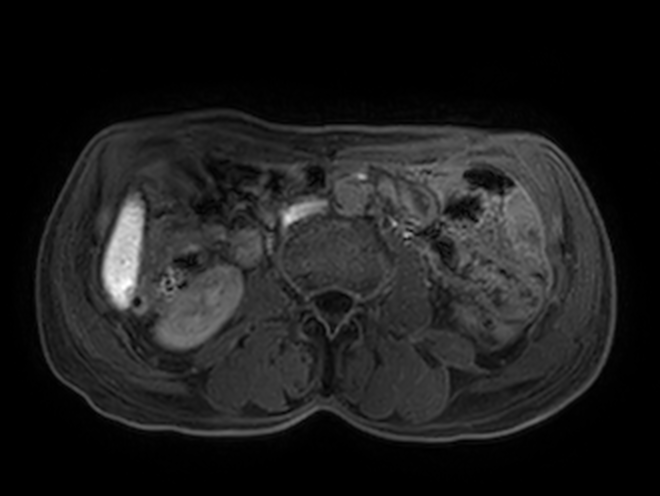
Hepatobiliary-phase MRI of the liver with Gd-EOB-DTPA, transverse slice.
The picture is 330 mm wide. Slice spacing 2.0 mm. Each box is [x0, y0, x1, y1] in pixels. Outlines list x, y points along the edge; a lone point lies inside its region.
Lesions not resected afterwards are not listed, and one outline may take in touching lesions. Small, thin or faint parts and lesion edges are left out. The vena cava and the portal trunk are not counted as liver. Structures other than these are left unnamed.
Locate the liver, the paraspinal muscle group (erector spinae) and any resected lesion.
Liver: [104, 202, 141, 303]. The right paraspinal muscle group (erector spinae) occupies [208, 320, 311, 409]. Left paraspinal muscle group (erector spinae): [346, 340, 449, 423].